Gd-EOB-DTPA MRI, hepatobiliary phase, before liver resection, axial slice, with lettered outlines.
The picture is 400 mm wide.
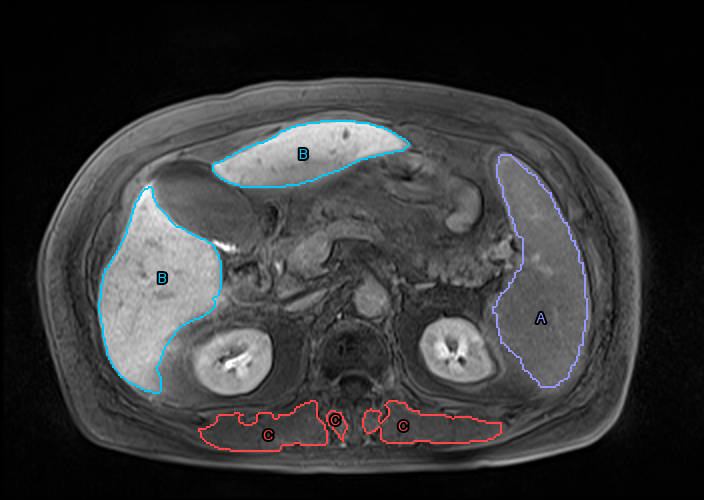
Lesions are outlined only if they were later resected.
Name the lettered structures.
A: spleen
B: liver
C: back muscle group (paraspinal)